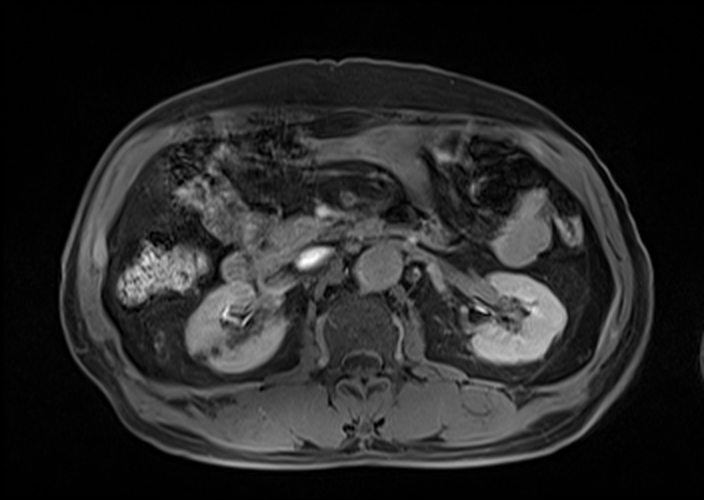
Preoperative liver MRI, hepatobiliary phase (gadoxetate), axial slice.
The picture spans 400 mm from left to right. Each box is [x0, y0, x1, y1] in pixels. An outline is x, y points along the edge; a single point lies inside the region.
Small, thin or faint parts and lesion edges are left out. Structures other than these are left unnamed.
The right paraspinal muscle group (erector spinae) lies at outline 290,388 319,388 325,390 330,402 340,396 357,402 359,417 353,425 343,426 341,449 322,449 304,441 293,451 246,451 232,445 216,429 214,418 222,408 250,396. Left paraspinal muscle group (erector spinae): outline 432,384 460,390 499,388 521,412 519,429 503,439 453,447 446,447 446,440 437,433 417,441 386,441 380,435 382,426 372,419 372,402 378,396 391,396 397,402 408,388.